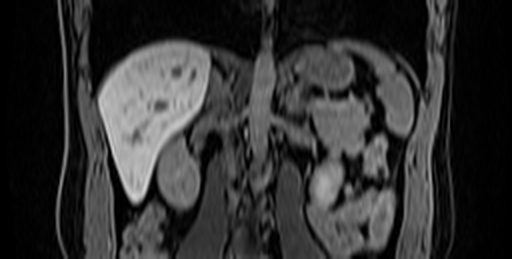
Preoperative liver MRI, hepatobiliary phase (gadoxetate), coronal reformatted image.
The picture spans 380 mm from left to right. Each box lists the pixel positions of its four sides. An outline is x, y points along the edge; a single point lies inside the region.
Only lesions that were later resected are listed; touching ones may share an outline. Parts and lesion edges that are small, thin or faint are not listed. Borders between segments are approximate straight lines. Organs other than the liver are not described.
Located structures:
- Segment 6: outline (101, 93) (203, 93) (197, 112) (181, 128) (170, 133) (163, 142) (153, 163) (147, 189) (139, 201) (132, 201) (128, 197) (118, 172) (98, 104)
- Segment 7: outline (157, 40) (190, 40) (193, 45) (201, 45) (205, 49) (209, 57) (209, 71) (204, 92) (102, 92) (106, 78) (124, 57) (128, 57) (136, 49) (154, 45)
This slice passes through no resected lesion.